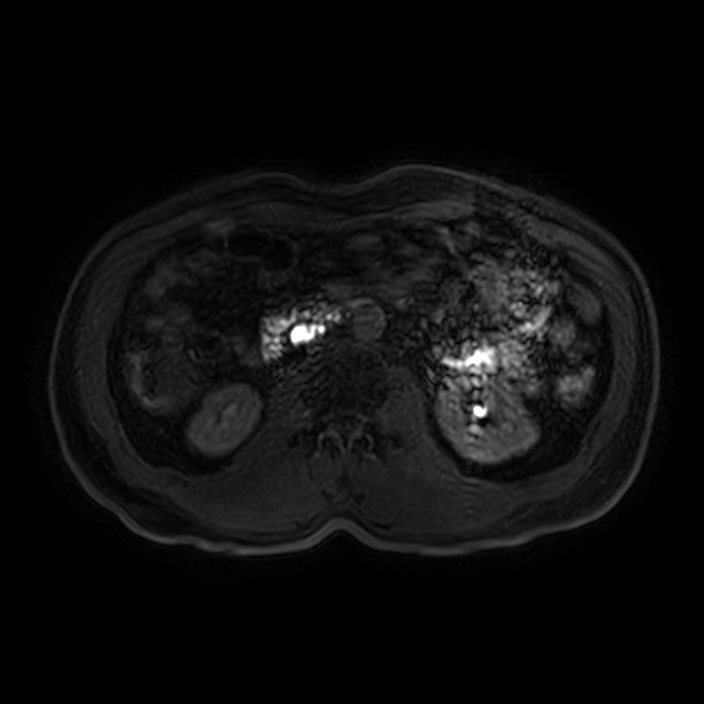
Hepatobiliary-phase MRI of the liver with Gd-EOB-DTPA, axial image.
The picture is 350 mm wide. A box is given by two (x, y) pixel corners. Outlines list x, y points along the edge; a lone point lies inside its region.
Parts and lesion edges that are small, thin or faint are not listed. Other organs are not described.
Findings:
- Right paraspinal muscle group: outline (298, 448) (310, 456) (329, 454) (339, 462) (337, 485) (335, 489) (327, 488) (331, 505) (323, 513) (293, 527) (244, 529) (222, 523) (196, 505) (194, 490) (247, 476)
- Left paraspinal muscle group: outline (392, 448) (417, 452) (448, 474) (505, 488) (509, 503) (485, 523) (455, 531) (406, 529) (399, 523) (380, 519) (368, 507) (360, 468) (370, 452) (387, 454)